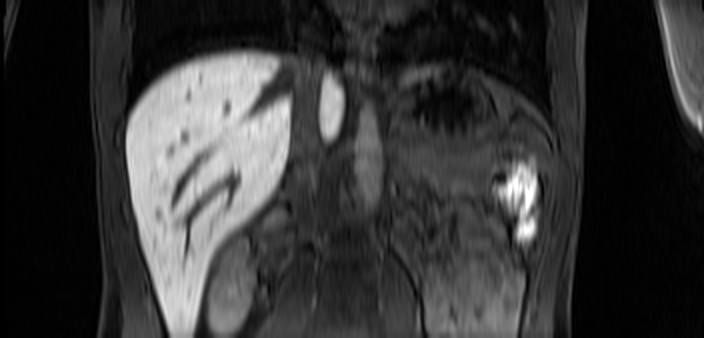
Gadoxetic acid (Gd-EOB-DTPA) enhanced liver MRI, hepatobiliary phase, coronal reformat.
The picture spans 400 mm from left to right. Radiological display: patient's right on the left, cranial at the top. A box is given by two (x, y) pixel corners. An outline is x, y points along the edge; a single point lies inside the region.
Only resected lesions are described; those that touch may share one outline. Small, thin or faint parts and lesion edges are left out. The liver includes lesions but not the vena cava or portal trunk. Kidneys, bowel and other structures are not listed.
The liver is seen at outline (224, 48) (249, 48) (251, 53) (270, 53) (279, 59) (281, 72) (275, 83) (291, 96) (289, 151) (271, 199) (262, 210) (246, 216) (239, 230) (231, 231) (209, 260) (193, 337) (168, 337) (168, 323) (150, 278) (130, 194) (128, 112) (140, 91) (171, 63) (182, 63) (199, 53) (222, 53) and outline (329, 69) (343, 80) (345, 91) (345, 114) (334, 142) (325, 142) (318, 130) (322, 75).